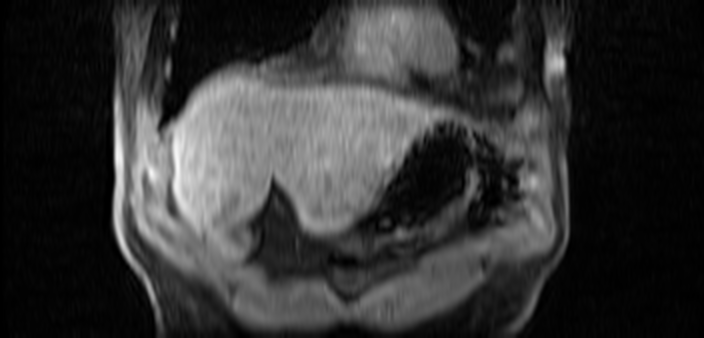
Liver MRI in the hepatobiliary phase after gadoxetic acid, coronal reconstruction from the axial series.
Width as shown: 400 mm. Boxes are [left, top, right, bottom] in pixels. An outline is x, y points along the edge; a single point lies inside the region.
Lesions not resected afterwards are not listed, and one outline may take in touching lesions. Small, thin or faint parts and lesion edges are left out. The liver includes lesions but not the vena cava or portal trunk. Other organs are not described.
The liver is seen at outline 223,69 246,69 265,85 289,90 292,85 373,85 449,114 409,138 401,167 385,175 367,209 340,231 303,231 292,196 272,179 244,226 217,226 199,237 176,199 174,128 194,91.